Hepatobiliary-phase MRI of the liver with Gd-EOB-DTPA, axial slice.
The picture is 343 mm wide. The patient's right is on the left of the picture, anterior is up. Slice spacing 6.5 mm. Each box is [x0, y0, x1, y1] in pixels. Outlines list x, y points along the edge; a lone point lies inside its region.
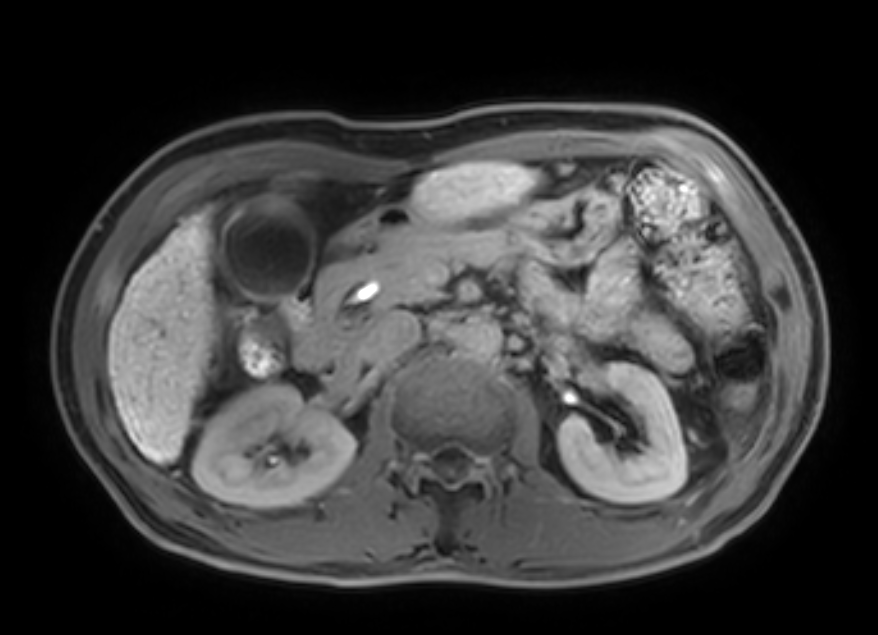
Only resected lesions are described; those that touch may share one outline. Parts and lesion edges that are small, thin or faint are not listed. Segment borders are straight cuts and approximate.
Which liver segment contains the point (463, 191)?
S3.
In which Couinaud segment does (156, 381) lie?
S6.
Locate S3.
[409, 161, 539, 221].
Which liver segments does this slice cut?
S3, S5 and S6.
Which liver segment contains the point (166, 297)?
S5.